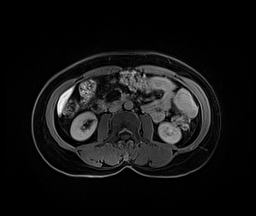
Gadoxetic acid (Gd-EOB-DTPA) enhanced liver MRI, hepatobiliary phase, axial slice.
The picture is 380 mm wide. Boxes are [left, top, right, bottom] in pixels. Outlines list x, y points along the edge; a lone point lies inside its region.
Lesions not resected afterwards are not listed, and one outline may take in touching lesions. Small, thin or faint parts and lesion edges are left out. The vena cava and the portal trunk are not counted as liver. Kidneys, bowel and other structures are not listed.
The liver lies at outline 71,88 72,89 71,90 70,94 68,96 68,97 66,99 66,100 64,102 64,103 62,105 62,107 61,108 60,112 58,113 57,107 58,106 58,102 59,101 60,97 67,90 68,90. The right paraspinal muscle group occupies outline 107,146 123,147 124,152 116,164 108,164 103,159 100,162 101,165 98,166 89,163 82,157 81,152 83,150 102,148. The left paraspinal muscle group is seen at outline 130,146 135,148 149,146 160,150 169,150 171,151 171,157 169,161 158,166 151,165 151,159 147,159 142,165 138,165 135,163 136,160 132,159.